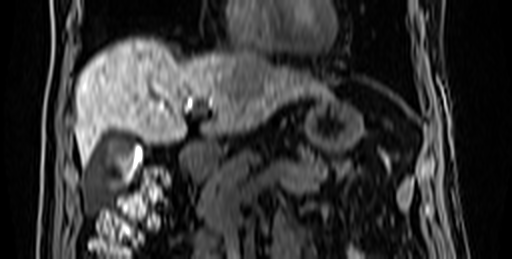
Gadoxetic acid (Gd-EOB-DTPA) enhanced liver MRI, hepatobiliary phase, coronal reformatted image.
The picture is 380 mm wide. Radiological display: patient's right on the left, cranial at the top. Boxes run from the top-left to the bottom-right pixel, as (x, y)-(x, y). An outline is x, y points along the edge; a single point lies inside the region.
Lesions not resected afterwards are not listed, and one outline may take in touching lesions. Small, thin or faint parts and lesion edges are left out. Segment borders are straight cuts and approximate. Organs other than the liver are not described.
S2 is seen at outline (216, 53) (259, 53) (269, 65) (279, 65) (281, 69) (297, 69) (299, 73) (306, 73) (315, 81) (322, 81) (331, 95) (328, 100) (322, 96) (297, 96) (274, 109) (210, 108) (206, 98) (210, 95) (218, 71). S3 occupies outline (217, 109) (272, 109) (273, 112) (255, 128) (247, 128) (244, 133) (216, 133) (214, 137) (209, 137) (207, 133) (202, 132) (202, 126) (205, 121) (212, 120). S4 lies at outline (133, 36) (158, 40) (175, 61) (190, 61) (206, 53) (217, 57) (209, 95) (179, 110) (185, 132) (178, 141) (161, 145) (126, 128) (109, 128) (100, 136) (94, 122) (86, 120) (82, 91) (86, 65) (104, 49). S5: outline (77, 121) (92, 121) (99, 134) (86, 161) (82, 160) (78, 148). S8 lies at outline (84, 69) (85, 69) (85, 75) (83, 78) (83, 87) (81, 91) (83, 94) (83, 104) (87, 110) (87, 116) (85, 120) (78, 120) (78, 106) (76, 104) (76, 90) (78, 87) (78, 82). The liver lesion lies at (212, 57)-(267, 104), in S2, 42 mm across on this slice.